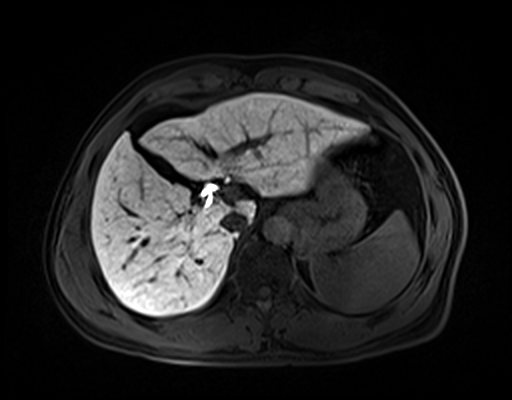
Preoperative liver MRI, hepatobiliary phase (gadoxetate), axial slice.
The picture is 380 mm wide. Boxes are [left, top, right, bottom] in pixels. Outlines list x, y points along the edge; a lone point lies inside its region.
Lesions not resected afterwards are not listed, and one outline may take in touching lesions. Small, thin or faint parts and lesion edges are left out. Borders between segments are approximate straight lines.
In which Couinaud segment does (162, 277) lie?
S6.
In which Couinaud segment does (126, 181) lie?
S5.
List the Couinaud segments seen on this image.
S1, S3, S4, S5 and S6.